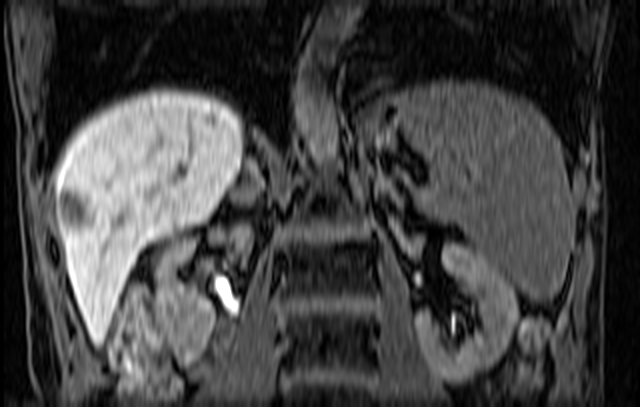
Preoperative liver MRI, hepatobiliary phase (gadoxetate), coronal reconstruction from the axial series.
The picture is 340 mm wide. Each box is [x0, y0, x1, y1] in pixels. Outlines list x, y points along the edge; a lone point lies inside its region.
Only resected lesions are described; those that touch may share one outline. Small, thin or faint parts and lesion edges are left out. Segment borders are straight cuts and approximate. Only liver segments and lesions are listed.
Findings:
- Segment 6: (105, 216)
- Segment 7: (167, 131)
- Hepatic lesion: [58, 187, 99, 236]; lying in segment 6; measuring 29 mm on this slice; darker than the surrounding parenchyma